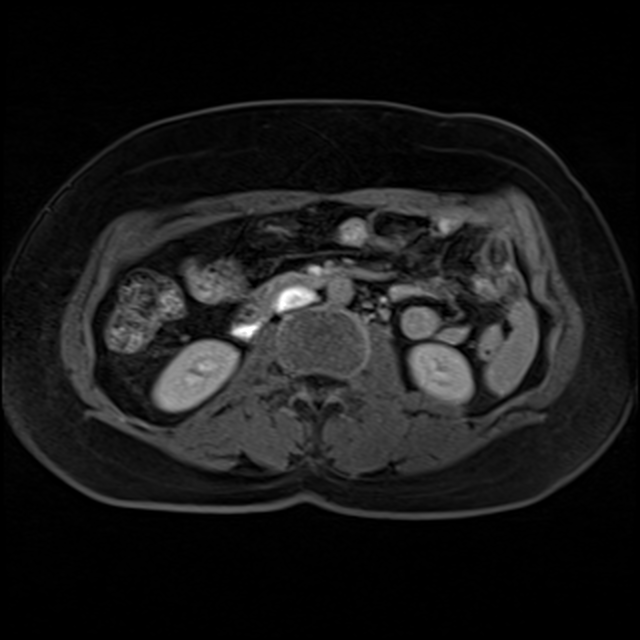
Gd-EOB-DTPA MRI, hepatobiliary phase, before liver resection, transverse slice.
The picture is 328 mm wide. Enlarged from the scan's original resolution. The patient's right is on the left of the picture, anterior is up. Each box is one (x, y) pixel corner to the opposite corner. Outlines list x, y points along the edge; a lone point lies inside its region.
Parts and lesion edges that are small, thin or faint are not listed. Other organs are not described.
{"right back muscle group (paraspinal)": "(170, 402) to (301, 469)", "left back muscle group (paraspinal)": "(320, 410) to (469, 473)"}